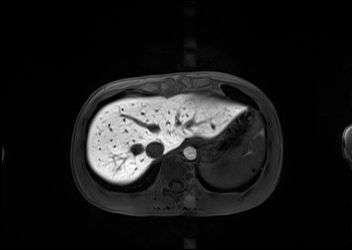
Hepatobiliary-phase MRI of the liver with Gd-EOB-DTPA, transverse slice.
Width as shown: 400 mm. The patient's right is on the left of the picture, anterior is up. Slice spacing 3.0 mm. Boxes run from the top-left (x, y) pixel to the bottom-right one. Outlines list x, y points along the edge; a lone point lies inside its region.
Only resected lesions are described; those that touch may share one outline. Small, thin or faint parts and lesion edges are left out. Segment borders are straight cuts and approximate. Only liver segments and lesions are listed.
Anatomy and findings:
- Segment 1: (160, 134) to (184, 153)
- Segment 2: (173, 94) to (247, 138)
- Segment 4: outline 171,96 174,97 172,133 163,135 159,140 138,97 167,98
- Segment 7: (87, 147) to (153, 183)
- Segment 8: outline 129,97 137,97 158,140 148,144 146,149 88,146 88,128 95,114 104,104
This slice passes through no resected lesion.